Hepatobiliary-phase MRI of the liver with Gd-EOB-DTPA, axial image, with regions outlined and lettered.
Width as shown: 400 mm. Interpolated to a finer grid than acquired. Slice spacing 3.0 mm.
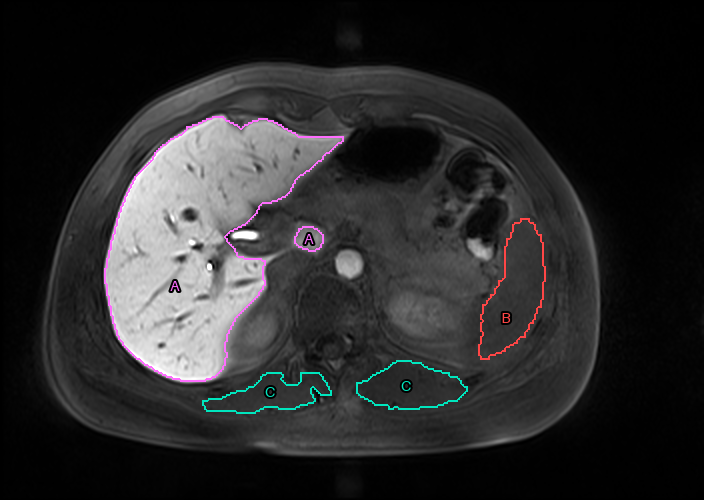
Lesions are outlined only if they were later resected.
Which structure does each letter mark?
A: liver
B: spleen
C: paraspinal muscle group (erector spinae)